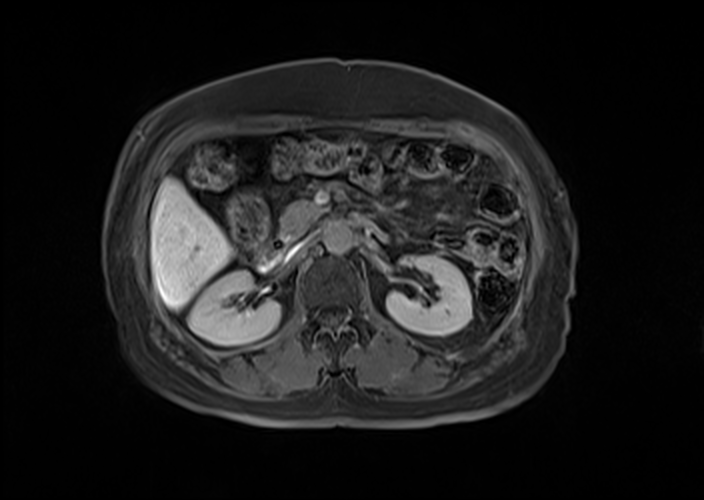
Hepatobiliary-phase MRI of the liver with Gd-EOB-DTPA, axial image.
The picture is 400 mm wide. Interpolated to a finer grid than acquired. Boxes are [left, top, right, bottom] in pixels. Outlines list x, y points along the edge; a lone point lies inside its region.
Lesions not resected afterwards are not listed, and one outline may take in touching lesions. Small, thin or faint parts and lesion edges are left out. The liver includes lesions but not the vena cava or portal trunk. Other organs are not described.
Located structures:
- Liver: outline 168,176 179,178 191,199 217,224 233,248 229,263 218,269 179,311 170,311 160,301 152,283 150,218 154,198
- Right back muscle group (paraspinal): outline 290,338 299,340 306,350 319,342 331,354 331,363 319,372 311,387 294,389 287,395 252,395 228,381 226,368 234,358 241,356 251,366 258,356
- Left back muscle group (paraspinal): outline 378,334 405,340 417,348 420,356 443,358 449,366 447,383 439,389 419,393 396,393 383,387 362,385 358,370 346,363 346,354 356,340 367,346
No lesion that was later resected is cut by this slice.